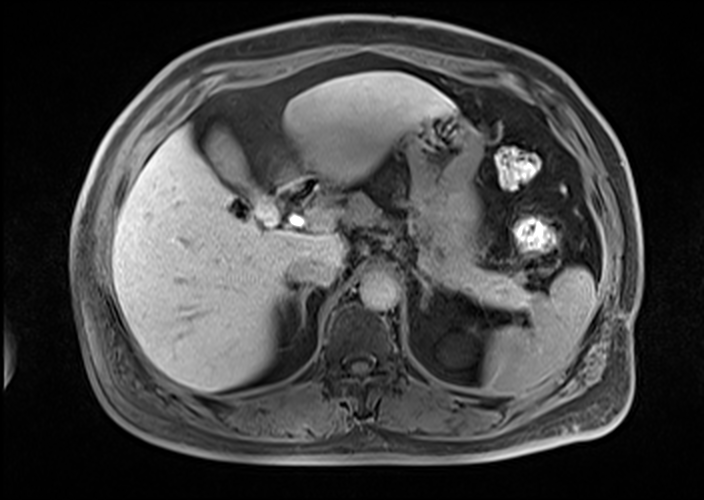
Liver MRI in the hepatobiliary phase after gadoxetic acid, axial image.
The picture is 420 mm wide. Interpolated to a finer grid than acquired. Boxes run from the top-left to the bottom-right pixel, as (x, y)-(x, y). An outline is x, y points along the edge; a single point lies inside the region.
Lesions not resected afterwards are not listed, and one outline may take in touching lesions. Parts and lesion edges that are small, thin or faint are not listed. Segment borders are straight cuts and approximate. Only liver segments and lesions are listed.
Couinaud segment I lies at (302, 236)-(345, 277). Couinaud segment III is seen at (282, 72)-(455, 181). Couinaud segment V: outline (186, 124) (195, 153) (203, 158) (221, 185) (231, 192) (233, 199) (229, 207) (233, 215) (242, 222) (253, 222) (262, 232) (285, 230) (299, 234) (303, 238) (299, 257) (271, 267) (114, 275) (116, 224) (124, 200) (150, 158). Couinaud segment VI is seen at (114, 266)-(281, 391).
No resected lesion lies on this slice.